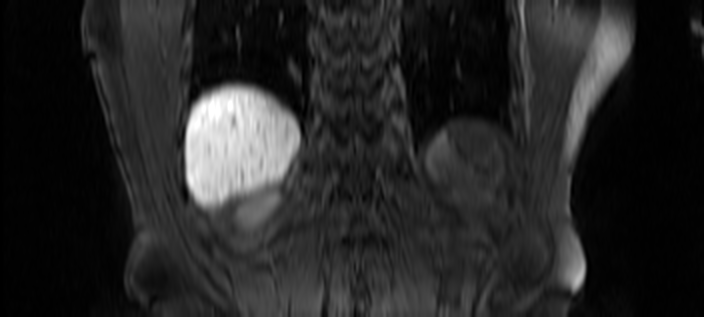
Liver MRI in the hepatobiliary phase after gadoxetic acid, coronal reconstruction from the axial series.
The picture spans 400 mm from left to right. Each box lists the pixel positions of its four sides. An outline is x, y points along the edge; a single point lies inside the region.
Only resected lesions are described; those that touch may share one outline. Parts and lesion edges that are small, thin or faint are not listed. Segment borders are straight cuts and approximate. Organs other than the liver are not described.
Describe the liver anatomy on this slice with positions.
Segment VI lies at (219, 160). Segment VII: (235, 107).
No resected lesion lies on this slice.